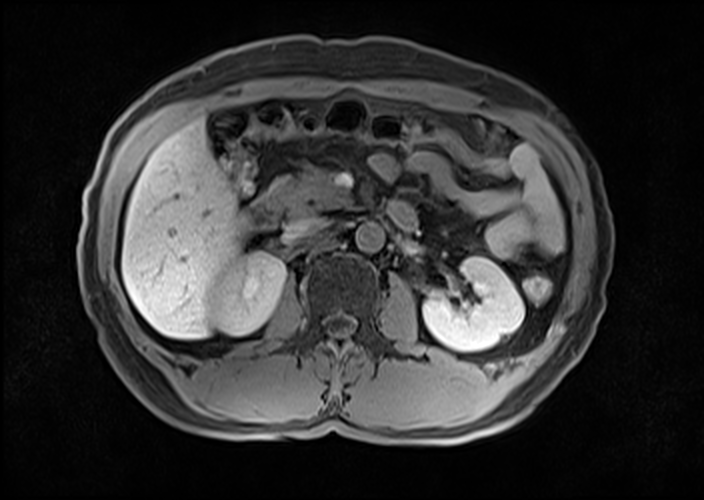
Gd-EOB-DTPA MRI, hepatobiliary phase, before liver resection, axial image.
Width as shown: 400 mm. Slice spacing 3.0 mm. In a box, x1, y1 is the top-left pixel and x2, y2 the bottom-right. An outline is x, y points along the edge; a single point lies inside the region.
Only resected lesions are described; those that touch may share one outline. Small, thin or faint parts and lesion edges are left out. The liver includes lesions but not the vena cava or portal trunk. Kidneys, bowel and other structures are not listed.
The liver lies at x1=122 y1=116 x2=235 y2=337. The right paraspinal muscle group (erector spinae) is seen at x1=188 y1=354 x2=329 y2=417. Left paraspinal muscle group (erector spinae): x1=344 y1=358 x2=493 y2=423.
No lesion that was later resected is cut by this slice.